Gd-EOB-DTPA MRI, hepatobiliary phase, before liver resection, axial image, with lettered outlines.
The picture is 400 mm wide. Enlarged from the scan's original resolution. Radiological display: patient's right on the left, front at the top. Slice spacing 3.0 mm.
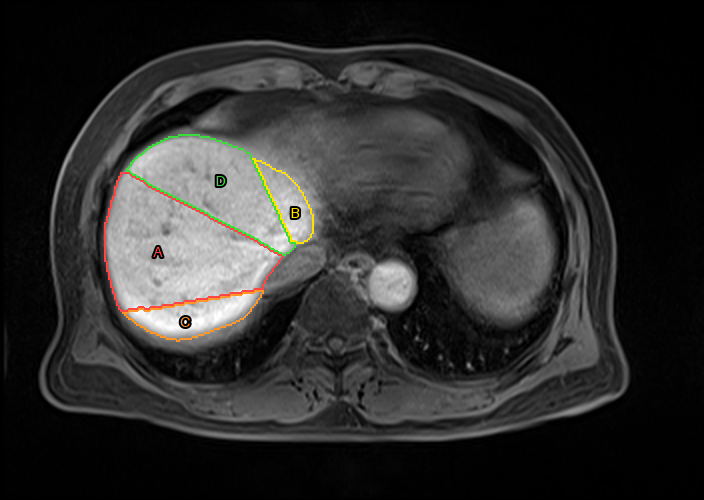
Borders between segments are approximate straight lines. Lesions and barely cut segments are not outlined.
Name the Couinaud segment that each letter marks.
A: Couinaud segment VIII
B: Couinaud segment II
C: Couinaud segment VII
D: Couinaud segment IV